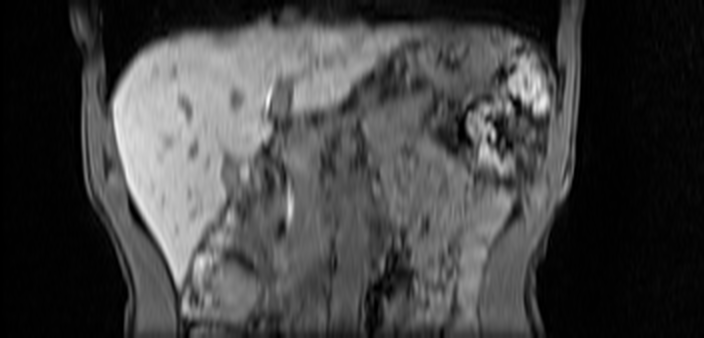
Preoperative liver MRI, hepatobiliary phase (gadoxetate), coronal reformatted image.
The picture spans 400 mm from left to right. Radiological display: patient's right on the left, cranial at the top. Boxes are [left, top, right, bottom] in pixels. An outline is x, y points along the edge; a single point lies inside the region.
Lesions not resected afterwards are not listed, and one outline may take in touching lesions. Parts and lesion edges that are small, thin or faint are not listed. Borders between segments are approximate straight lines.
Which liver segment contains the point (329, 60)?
Segment II.
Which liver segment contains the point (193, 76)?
Segment VIII.
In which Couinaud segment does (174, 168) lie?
Segment V.
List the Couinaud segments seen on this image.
Segments II, III, IV, V and VIII.
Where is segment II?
[292, 26, 417, 94].